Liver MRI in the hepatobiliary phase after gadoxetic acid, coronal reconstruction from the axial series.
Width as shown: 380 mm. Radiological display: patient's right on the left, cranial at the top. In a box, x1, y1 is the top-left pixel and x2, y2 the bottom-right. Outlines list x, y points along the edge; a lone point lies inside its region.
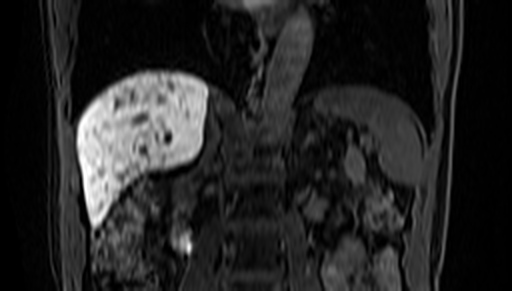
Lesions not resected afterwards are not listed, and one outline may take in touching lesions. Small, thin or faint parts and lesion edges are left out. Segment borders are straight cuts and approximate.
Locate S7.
Outline 134,73 185,73 187,77 197,77 202,81 207,90 207,103 201,128 80,128 80,122 94,98 117,81 132,77.
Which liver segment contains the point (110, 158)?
S6.
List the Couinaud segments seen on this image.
S6 and S7.